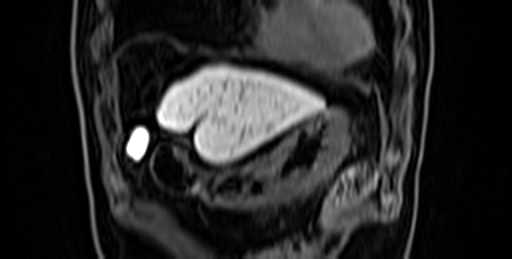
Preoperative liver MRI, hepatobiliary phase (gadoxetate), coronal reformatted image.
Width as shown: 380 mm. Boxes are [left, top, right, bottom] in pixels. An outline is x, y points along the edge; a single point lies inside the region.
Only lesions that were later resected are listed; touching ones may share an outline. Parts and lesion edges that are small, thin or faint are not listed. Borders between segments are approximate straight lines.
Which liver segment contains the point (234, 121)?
S3.
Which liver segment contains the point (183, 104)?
S4.
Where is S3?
Outline 214,89 306,89 309,93 314,93 321,104 315,112 303,116 295,124 289,124 280,133 274,133 242,157 235,157 232,161 217,165 214,161 207,161 196,144 200,114.
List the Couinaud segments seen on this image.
S2, S3 and S4.
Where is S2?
Outline 222,65 229,65 231,69 255,69 257,73 272,73 275,77 282,77 285,81 300,85 301,88 214,88 214,78.
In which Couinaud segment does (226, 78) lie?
S2.